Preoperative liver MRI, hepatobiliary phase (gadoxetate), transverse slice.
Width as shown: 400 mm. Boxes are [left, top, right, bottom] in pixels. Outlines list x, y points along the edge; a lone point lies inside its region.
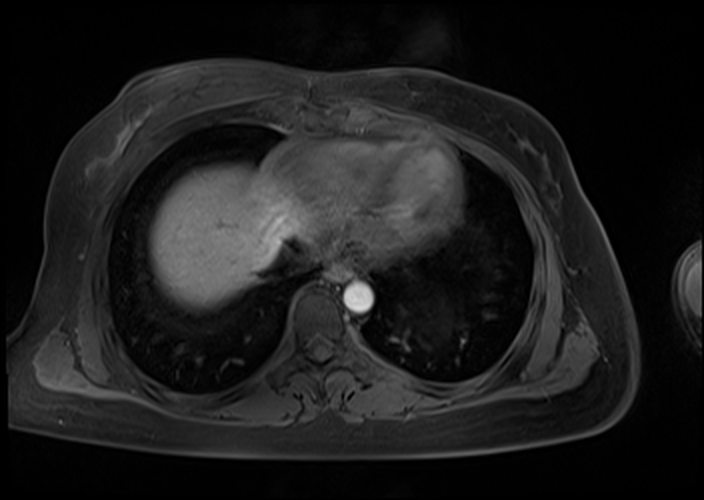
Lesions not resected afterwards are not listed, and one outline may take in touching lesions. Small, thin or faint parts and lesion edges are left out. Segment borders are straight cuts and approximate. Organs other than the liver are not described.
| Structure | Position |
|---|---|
| S4 | outline 226,170 267,180 279,190 289,208 291,227 280,235 277,241 266,233 212,173 |
| S7 | outline 240,282 241,283 235,289 232,289 223,297 220,297 211,303 192,303 186,299 190,296 207,292 208,290 215,290 216,288 223,288 224,286 229,286 230,284 239,284 |
| S8 | outline 210,172 265,233 274,242 279,242 279,249 269,263 245,281 182,297 160,277 154,255 154,232 168,198 190,180 |